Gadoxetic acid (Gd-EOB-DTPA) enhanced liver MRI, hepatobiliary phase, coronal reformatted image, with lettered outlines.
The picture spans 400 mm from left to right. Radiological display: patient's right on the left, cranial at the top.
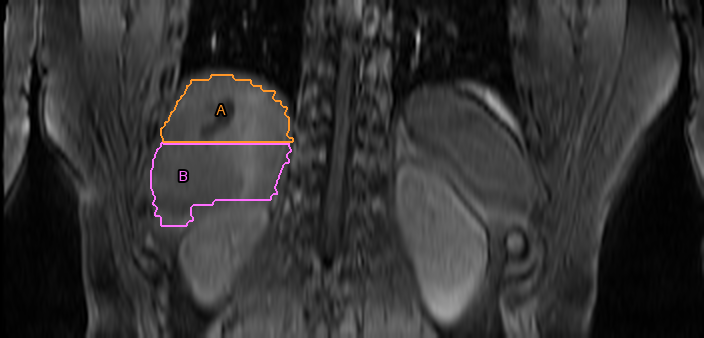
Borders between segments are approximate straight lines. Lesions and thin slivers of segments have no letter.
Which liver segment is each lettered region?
A: S7
B: S6